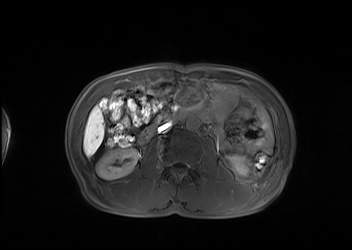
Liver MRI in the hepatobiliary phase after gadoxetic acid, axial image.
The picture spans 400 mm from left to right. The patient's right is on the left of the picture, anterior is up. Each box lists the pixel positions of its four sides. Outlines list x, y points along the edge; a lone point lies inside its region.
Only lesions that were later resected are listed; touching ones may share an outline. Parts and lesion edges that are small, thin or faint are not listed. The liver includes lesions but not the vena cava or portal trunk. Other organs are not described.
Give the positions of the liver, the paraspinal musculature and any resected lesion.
Liver: left=83, top=105, right=105, bottom=156. The right paraspinal musculature lies at left=111, top=179, right=174, bottom=210. The left paraspinal musculature lies at left=182, top=180, right=252, bottom=211.
No lesion that was later resected is cut by this slice.